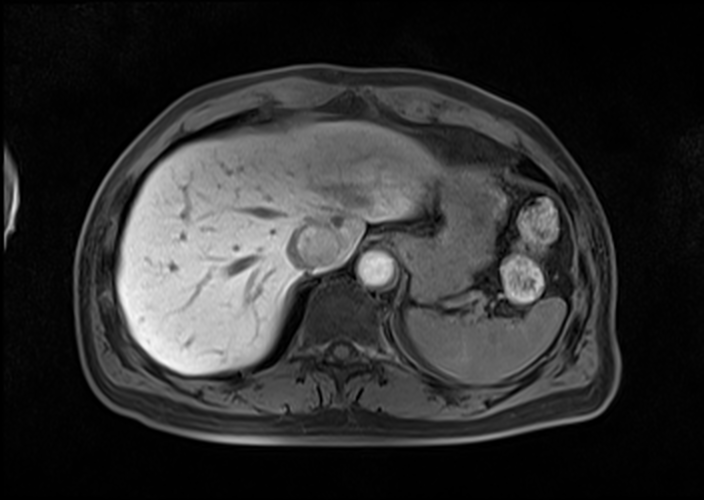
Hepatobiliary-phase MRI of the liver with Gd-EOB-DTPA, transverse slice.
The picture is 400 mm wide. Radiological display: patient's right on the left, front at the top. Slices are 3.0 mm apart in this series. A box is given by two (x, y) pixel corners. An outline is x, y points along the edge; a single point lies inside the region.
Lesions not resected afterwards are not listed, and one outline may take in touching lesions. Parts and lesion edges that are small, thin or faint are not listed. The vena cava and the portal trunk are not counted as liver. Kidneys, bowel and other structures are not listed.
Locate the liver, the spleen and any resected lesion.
Liver: (118, 122)-(439, 373). The spleen occupies (408, 298)-(565, 383). Liver lesion: (296, 182)-(373, 267), 54 mm across on this slice.